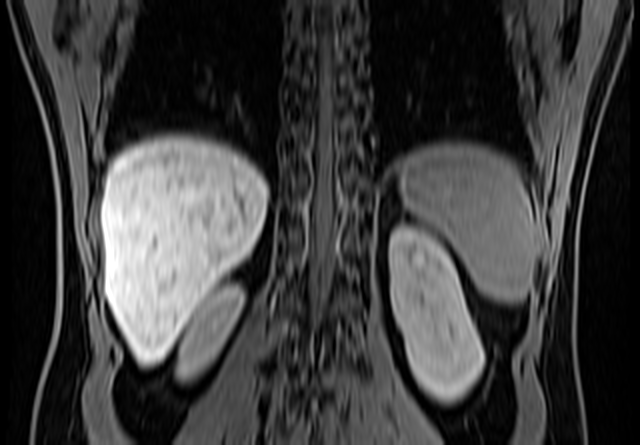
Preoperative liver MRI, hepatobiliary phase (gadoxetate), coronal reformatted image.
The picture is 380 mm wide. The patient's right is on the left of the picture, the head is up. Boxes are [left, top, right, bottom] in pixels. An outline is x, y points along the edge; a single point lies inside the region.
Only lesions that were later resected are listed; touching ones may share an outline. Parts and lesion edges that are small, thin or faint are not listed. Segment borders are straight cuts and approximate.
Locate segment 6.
Outline 104,238 255,238 255,241 247,256 223,272 201,302 195,304 163,357 156,363 141,363 120,327 106,291.
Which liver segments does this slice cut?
Segments 6 and 7.
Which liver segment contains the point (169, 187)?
Segment 7.
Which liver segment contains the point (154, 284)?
Segment 6.